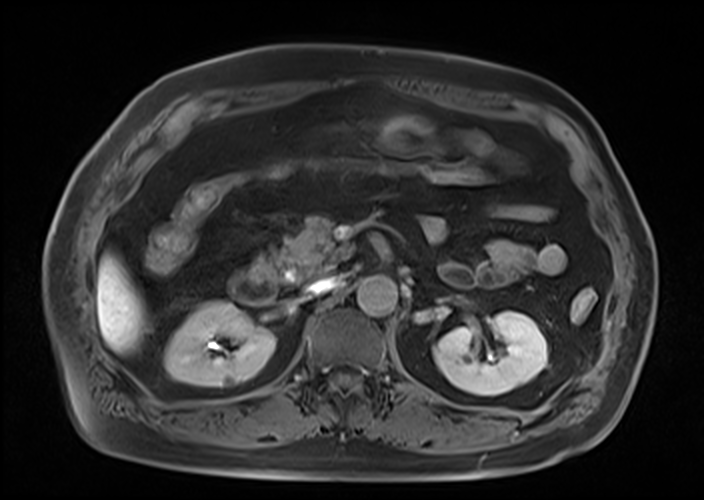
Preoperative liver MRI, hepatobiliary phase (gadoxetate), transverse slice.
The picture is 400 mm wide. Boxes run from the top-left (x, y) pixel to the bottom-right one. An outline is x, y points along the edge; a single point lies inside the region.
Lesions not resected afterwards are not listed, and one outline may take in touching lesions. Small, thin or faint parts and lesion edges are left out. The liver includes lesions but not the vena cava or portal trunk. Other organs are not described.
{"liver": "(96, 248) to (143, 355)", "right paraspinal muscle group": "(166, 396) to (335, 447)", "left paraspinal muscle group": "(348, 402) to (515, 451)"}
This slice passes through no resected lesion.